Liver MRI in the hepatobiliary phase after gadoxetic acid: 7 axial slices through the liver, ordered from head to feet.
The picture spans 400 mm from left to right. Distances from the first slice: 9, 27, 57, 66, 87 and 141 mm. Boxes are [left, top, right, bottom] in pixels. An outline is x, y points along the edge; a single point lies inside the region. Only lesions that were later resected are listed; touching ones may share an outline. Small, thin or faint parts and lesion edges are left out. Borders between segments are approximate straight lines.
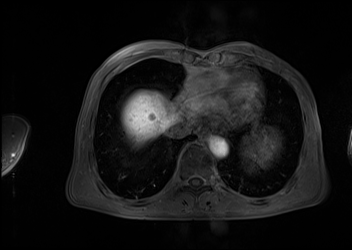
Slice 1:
Shows segments IV and VIII.
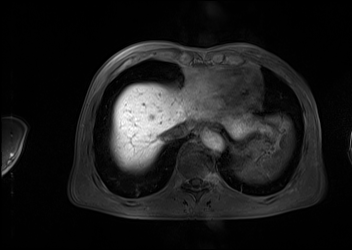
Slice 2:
Shows segments II, IV, VII and VIII. Lesion 2 at [149, 109, 154, 114], in segment VIII, 7 mm across on this slice.
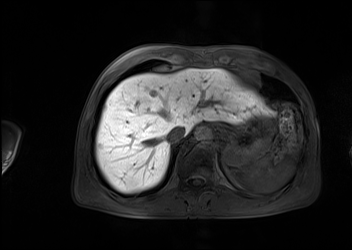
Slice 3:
Shows segments I, II, IV, VII and VIII.
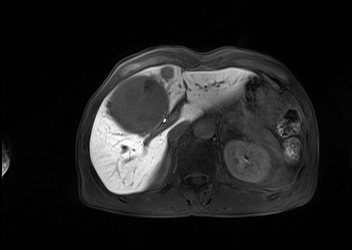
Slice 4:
Shows segments I, III, IV, V and VI. Lesion 1 at [107, 66, 174, 135], lying in segment V with extension into segment IV, 90 mm across on this slice, darker than the surrounding parenchyma.
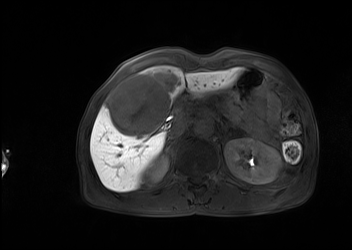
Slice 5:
Shows segments III, IV, V and VI. Lesion 1 at [103, 68, 181, 138], lying in segment V with extension into segment IV, measuring 95 mm on this slice, hypointense to the surrounding liver.
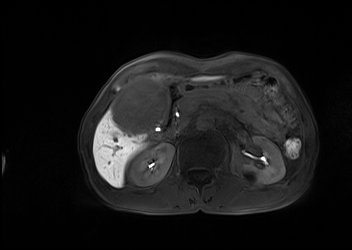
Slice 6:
Shows segments III, IV, V and VI. Lesion 1 at [111, 79, 168, 134], lying in segment V, extending into segment IV, 72 mm across on this slice, hypointense relative to the liver.
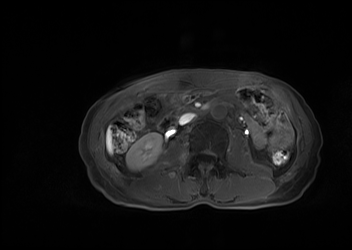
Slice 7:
Shows the liver.
Impression: lesion 1 in segment V with extension into segment IV, up to 97 mm across; lesion 2 in segment VIII, up to 7 mm across; later resected.